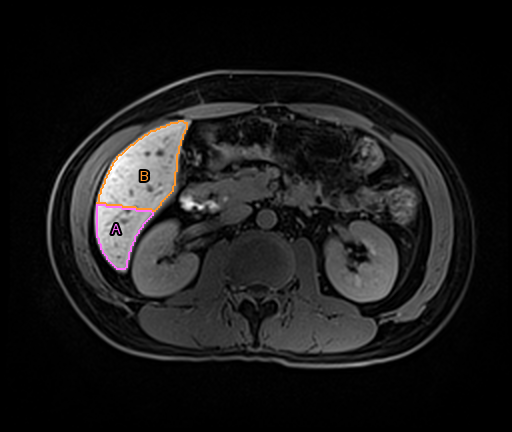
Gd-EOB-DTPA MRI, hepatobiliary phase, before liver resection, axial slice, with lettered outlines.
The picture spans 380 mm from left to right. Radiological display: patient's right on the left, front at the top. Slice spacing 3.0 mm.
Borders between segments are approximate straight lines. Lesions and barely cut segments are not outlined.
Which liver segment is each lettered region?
A: segment VI
B: segment V